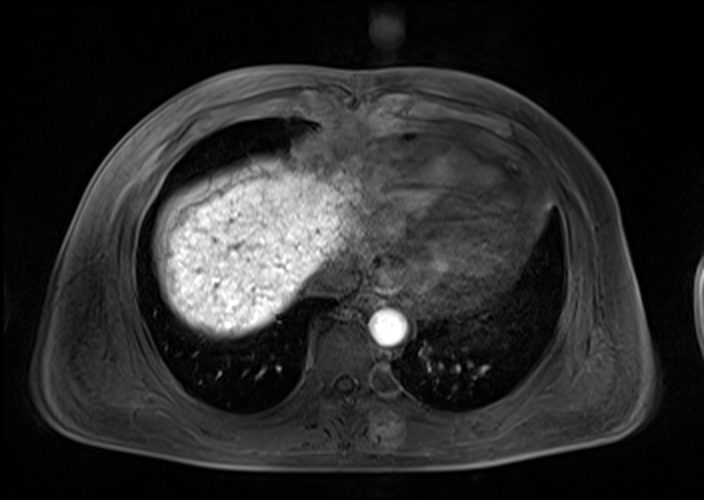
Preoperative liver MRI, hepatobiliary phase (gadoxetate), axial slice.
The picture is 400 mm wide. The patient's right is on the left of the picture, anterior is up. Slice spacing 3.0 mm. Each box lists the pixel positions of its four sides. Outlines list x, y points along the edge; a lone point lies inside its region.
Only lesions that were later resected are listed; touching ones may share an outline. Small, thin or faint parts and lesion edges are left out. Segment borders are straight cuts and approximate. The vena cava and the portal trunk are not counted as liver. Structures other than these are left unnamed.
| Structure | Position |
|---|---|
| liver | outline (282, 172) (307, 172) (322, 180) (331, 180) (338, 172) (345, 172) (355, 178) (361, 190) (361, 201) (357, 206) (359, 227) (337, 253) (325, 254) (327, 259) (293, 292) (289, 303) (271, 321) (251, 331) (212, 329) (194, 317) (174, 293) (168, 275) (170, 236) (196, 208) (238, 186) (267, 180) |